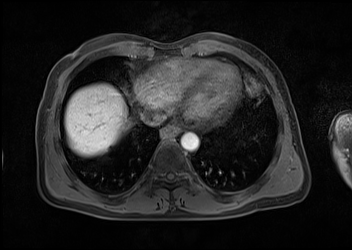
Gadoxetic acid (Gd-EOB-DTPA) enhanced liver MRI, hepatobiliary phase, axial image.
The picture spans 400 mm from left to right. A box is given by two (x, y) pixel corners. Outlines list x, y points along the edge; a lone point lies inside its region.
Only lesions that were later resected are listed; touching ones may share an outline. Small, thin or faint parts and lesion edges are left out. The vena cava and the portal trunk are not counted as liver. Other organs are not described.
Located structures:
- Liver: outline (100, 83) (111, 85) (123, 98) (127, 110) (126, 121) (122, 128) (123, 132) (112, 145) (95, 155) (83, 155) (72, 148) (67, 139) (67, 134) (64, 127) (65, 108) (68, 100) (77, 90)